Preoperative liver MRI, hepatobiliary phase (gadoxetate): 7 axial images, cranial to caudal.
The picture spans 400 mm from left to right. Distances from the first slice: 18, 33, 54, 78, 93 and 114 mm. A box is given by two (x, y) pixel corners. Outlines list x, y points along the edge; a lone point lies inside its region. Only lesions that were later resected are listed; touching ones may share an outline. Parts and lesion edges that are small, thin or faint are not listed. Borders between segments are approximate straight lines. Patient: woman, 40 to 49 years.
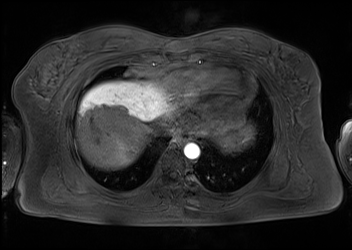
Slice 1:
Seen here: Couinaud segments IV, VII and VIII. Hepatic lesion at (77, 104)-(146, 166), located in Couinaud segment VII, partly also Couinaud segment VIII, measuring 81 mm on this slice, darker than the surrounding parenchyma.
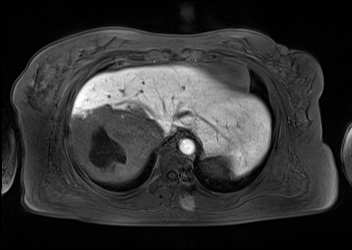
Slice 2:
Seen here: Couinaud segments I, II, IV, VII and VIII. Hepatic lesion at (68, 105)-(156, 178), located in Couinaud segment VII, longest diameter 102 mm here, hypointense relative to the liver.
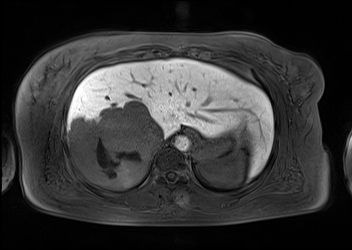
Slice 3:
Seen here: Couinaud segments I, II, IV, VII and VIII. Hepatic lesion at (66, 101)-(162, 188), located in Couinaud segment VII with extension into Couinaud segment VIII, 109 mm across on this slice, hypointense relative to the liver.
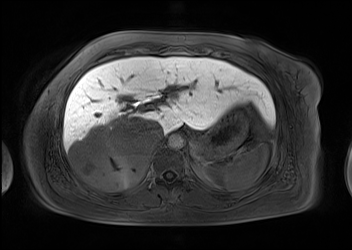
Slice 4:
Seen here: Couinaud segments I, III, IV, V and VI. Hepatic lesion at (67, 116)-(154, 190), located in Couinaud segment VI, measuring 99 mm on this slice, darker than the surrounding parenchyma.
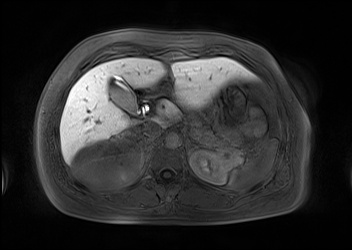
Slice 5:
Seen here: Couinaud segments I, III, IV, V and VI. Hepatic lesion at (69, 128)-(143, 190), located in Couinaud segment VI, 87 mm across on this slice, darker than the surrounding parenchyma.
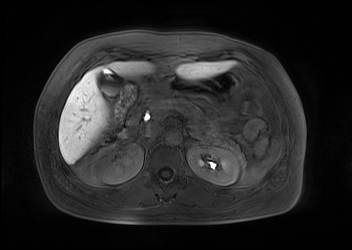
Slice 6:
Seen here: Couinaud segments III, IV, V and VI. Hepatic lesion at outline (92, 154) (93, 154) (93, 155) (91, 159) (91, 167) (93, 173) (99, 179) (98, 182) (95, 184) (91, 182) (86, 182) (80, 175) (72, 168) (73, 164) (76, 164) (78, 161) (84, 159), lying in Couinaud segment VI, 36 mm across on this slice, hypointense to the surrounding liver.
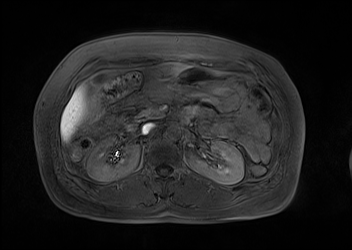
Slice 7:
Seen here: the liver.
Impression: hepatic lesion in Couinaud segment VII with extension into Couinaud segment VI, up to 110 mm across; later resected. Histology of the resected specimen: hepatic hemangioma.